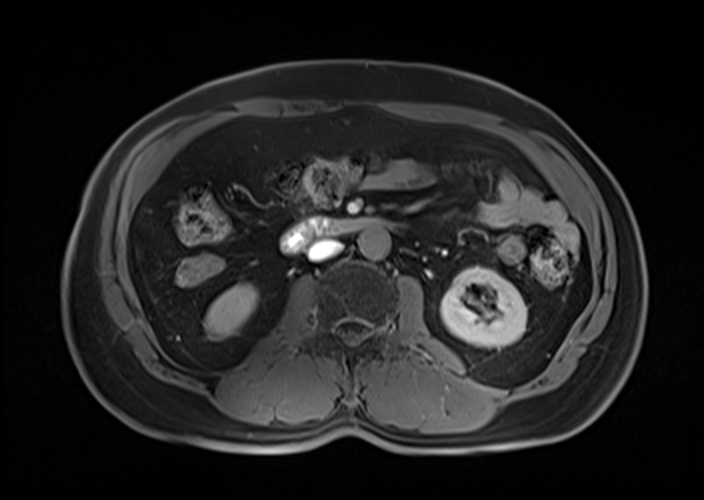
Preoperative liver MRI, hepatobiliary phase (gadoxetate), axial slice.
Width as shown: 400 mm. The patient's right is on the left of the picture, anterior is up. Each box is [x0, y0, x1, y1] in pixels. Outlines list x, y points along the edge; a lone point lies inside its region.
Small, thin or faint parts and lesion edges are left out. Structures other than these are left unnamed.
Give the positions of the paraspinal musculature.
The right paraspinal musculature is seen at [216, 354, 341, 421]. The left paraspinal musculature lies at [358, 356, 489, 431].